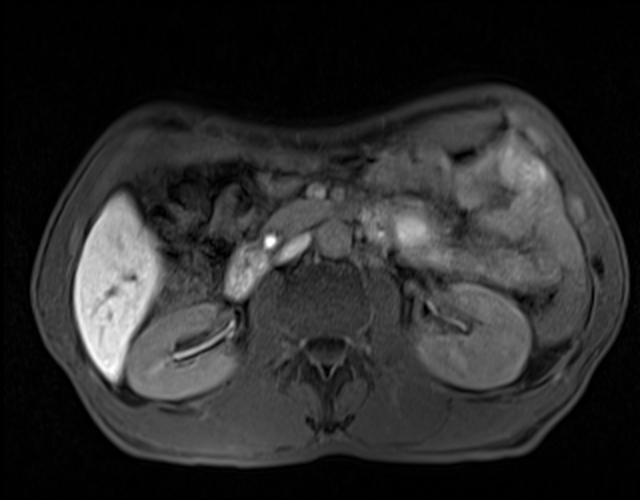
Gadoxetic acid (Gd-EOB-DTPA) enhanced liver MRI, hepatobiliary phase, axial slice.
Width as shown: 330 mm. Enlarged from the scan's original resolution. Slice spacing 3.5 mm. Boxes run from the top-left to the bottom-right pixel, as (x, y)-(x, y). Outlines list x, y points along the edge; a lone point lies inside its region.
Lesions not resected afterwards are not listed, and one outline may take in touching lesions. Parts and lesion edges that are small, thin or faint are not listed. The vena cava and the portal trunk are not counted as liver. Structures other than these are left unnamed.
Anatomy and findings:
- Liver: (72, 192)-(161, 379)
- Right back muscle group (paraspinal): (255, 414)
- Left back muscle group (paraspinal): (396, 407)
No resected lesion lies on this slice.